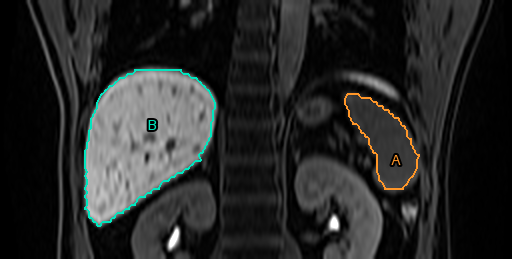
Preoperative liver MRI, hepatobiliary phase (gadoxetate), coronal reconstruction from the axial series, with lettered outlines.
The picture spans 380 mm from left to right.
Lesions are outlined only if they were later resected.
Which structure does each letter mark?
A: spleen
B: liver